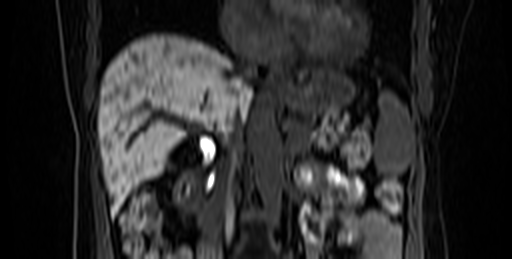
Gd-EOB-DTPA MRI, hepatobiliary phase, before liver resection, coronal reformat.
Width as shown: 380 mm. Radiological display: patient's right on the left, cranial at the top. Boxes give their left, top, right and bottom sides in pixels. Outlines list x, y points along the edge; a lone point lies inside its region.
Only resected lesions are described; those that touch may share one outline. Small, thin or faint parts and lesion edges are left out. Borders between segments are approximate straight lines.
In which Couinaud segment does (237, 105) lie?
Segment I.
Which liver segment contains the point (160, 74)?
Segment VIII.
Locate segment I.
Outline (238, 82) (240, 82) (242, 86) (251, 87) (251, 101) (249, 103) (249, 109) (243, 122) (240, 118) (235, 118) (233, 120) (233, 126) (230, 131) (217, 131) (214, 120) (224, 99) (226, 99) (228, 95) (236, 89).
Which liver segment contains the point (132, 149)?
Segment V.
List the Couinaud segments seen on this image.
Segments I, IV, V and VIII.
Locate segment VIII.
Outline (145, 33) (180, 33) (202, 41) (225, 58) (221, 76) (227, 97) (214, 119) (176, 118) (174, 114) (165, 118) (98, 118) (110, 62).